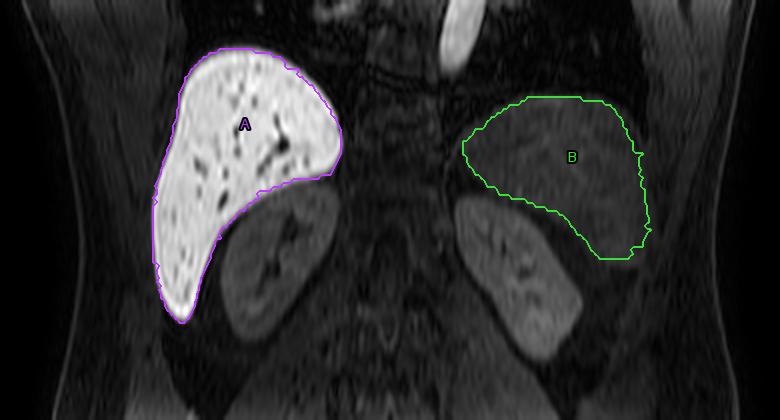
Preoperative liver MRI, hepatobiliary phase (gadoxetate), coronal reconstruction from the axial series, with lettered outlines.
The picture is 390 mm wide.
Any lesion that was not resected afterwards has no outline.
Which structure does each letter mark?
A: liver
B: spleen